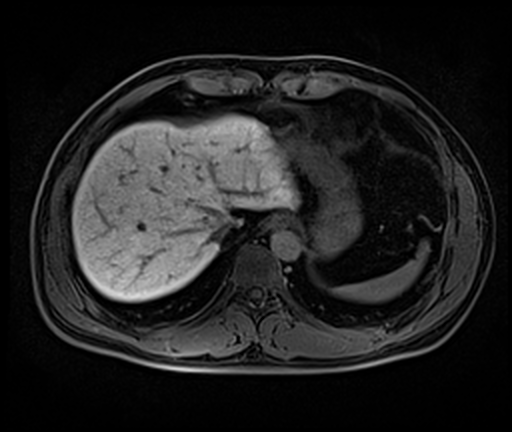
Liver MRI in the hepatobiliary phase after gadoxetic acid, transverse slice.
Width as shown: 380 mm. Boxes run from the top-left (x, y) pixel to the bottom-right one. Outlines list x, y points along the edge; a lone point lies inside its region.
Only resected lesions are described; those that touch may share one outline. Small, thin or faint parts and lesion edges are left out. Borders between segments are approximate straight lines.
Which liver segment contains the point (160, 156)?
Segment IV (left medial section).
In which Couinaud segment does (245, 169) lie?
Segment II (left lateral section, superior).
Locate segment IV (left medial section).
Outline 138,122 167,122 187,130 189,141 199,158 213,195 225,210 225,215 214,217 189,203 154,191 94,161 96,152 104,142 120,130.
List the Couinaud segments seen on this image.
Segments II, IV, VII and VIII.
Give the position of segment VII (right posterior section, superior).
Outline 204,238 209,238 210,242 217,244 215,255 201,271 181,287 157,297 139,301 114,299 102,293 82,269 82,266.